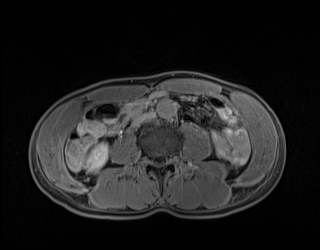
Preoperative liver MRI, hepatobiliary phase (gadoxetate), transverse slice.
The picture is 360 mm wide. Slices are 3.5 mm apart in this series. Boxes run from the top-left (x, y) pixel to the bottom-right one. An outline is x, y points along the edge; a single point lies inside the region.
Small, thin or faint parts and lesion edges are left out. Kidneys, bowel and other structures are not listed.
The right paraspinal muscle group (erector spinae) is seen at (91, 178) to (156, 208). The left paraspinal muscle group (erector spinae) is seen at (167, 177) to (228, 206).